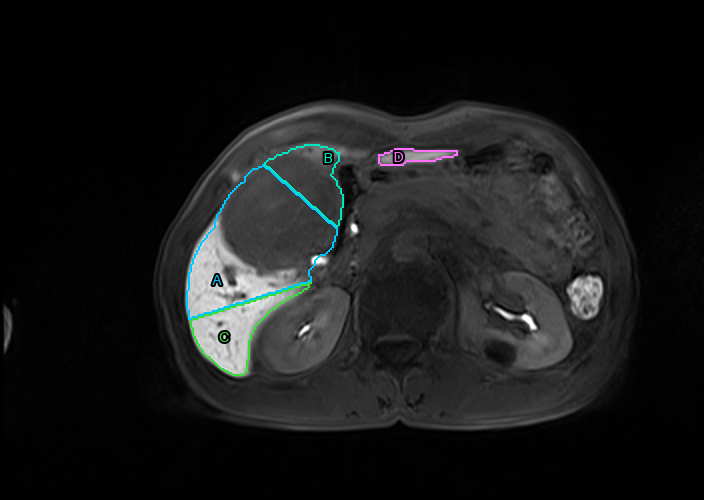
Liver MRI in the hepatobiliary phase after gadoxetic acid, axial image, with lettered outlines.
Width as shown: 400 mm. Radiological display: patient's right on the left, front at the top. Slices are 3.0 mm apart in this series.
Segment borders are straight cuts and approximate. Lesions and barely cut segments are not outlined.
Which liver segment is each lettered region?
A: segment 5
B: segment 4
C: segment 6
D: segment 3